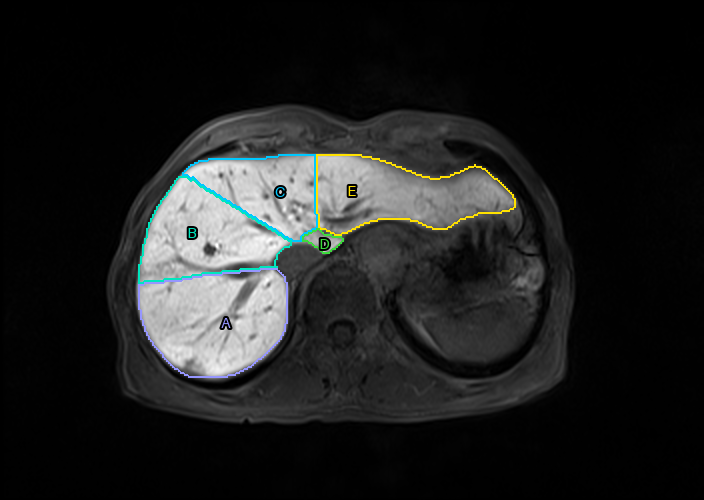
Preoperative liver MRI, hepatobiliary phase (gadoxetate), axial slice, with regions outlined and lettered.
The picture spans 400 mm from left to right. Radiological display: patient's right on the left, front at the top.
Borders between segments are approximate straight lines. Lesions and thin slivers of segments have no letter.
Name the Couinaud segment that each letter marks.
A: segment VII (right posterior section, superior)
B: segment VIII (right anterior section, superior)
C: segment IV (left medial section)
D: segment I (caudate lobe)
E: segment II (left lateral section, superior)